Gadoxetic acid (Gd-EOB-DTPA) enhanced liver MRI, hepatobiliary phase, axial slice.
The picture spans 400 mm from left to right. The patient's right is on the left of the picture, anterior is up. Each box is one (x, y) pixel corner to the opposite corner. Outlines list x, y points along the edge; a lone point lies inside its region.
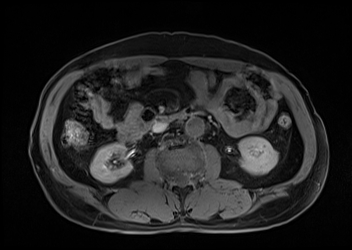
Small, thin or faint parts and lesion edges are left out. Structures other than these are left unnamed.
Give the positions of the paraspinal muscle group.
The right paraspinal muscle group occupies (109, 189) to (180, 222). Left paraspinal muscle group: (185, 187) to (251, 220).